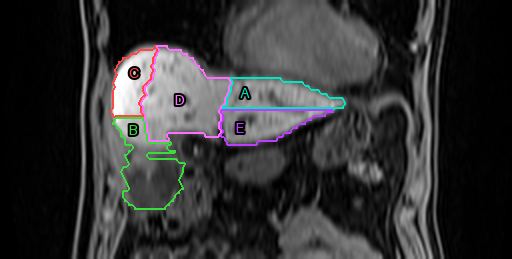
Gd-EOB-DTPA MRI, hepatobiliary phase, before liver resection, coronal reformat, with regions outlined and lettered.
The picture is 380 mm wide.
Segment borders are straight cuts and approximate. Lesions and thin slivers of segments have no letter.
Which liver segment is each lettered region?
A: S2
B: S5
C: S8
D: S4
E: S3